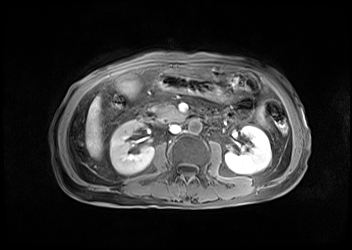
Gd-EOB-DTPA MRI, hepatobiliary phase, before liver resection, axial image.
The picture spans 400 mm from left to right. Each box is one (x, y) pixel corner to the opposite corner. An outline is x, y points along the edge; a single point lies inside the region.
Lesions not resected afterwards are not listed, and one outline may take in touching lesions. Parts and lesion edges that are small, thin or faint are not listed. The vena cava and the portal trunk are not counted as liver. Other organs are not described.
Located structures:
- Liver: outline 96,96 100,97 100,124 103,140 103,149 100,158 93,158 88,150 86,142 86,120 90,105
- Right paraspinal muscle group (erector spinae): outline 153,182 164,183 167,185 177,183 184,187 184,194 179,199 168,199 153,195 131,195 125,192 125,188 131,184 148,185
- Left paraspinal muscle group (erector spinae): (203, 194)